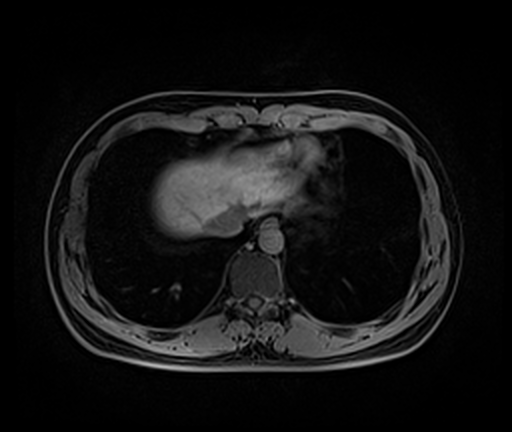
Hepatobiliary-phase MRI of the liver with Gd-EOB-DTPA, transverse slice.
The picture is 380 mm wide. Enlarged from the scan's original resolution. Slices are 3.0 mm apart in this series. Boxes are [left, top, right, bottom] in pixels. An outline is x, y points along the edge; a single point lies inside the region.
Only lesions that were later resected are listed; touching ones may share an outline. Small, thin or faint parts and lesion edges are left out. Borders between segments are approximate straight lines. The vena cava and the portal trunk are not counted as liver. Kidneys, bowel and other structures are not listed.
{"liver": "[156, 160, 289, 233]"}